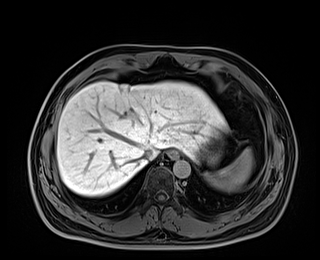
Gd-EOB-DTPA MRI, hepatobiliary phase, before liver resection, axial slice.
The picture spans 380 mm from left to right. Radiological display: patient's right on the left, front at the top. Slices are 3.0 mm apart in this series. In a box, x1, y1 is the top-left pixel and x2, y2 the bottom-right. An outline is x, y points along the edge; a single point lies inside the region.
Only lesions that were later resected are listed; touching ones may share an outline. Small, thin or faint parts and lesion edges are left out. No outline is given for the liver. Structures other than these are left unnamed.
The spleen lies at outline 248,148 250,150 251,155 251,168 245,179 240,184 234,187 222,187 207,179 208,175 216,174 234,164.